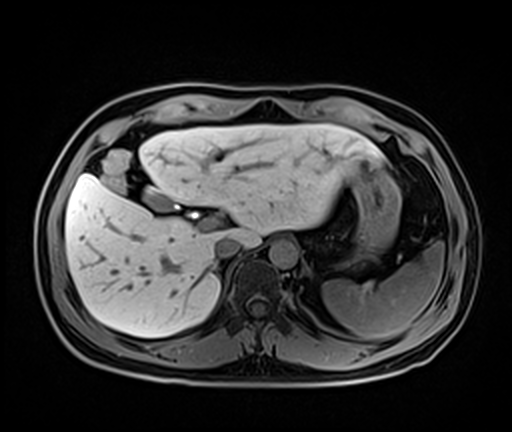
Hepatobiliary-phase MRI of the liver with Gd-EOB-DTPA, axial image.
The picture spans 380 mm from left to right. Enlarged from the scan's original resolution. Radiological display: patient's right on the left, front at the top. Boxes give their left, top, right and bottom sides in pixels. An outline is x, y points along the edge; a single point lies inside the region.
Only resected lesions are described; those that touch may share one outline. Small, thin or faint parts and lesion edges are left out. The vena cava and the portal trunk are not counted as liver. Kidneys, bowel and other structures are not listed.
The liver lies at outline (326, 122) (365, 136) (393, 167) (348, 177) (319, 223) (256, 233) (261, 247) (242, 251) (231, 235) (220, 237) (219, 295) (183, 329) (122, 335) (86, 309) (64, 235) (76, 178) (91, 176) (118, 198) (179, 218) (196, 234) (239, 230) (217, 205) (164, 197) (140, 165) (142, 140) (174, 128). The spleen lies at outline (438, 242) (443, 244) (443, 273) (429, 303) (399, 333) (389, 337) (360, 337) (328, 313) (322, 297) (326, 282) (345, 280) (359, 286) (364, 280) (371, 280) (375, 288) (376, 284) (389, 280) (406, 266) (419, 262).